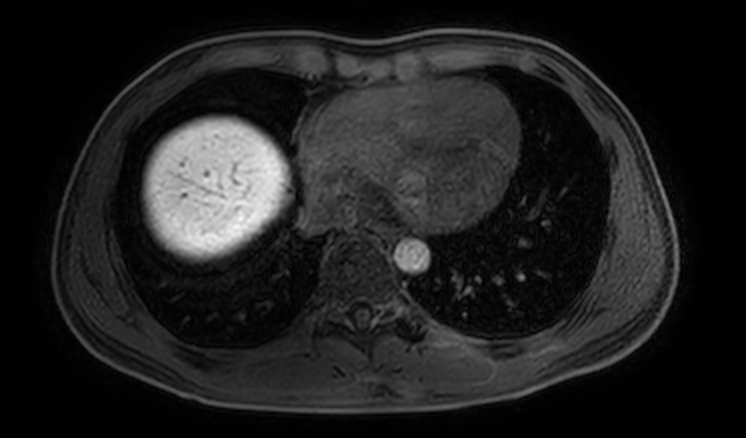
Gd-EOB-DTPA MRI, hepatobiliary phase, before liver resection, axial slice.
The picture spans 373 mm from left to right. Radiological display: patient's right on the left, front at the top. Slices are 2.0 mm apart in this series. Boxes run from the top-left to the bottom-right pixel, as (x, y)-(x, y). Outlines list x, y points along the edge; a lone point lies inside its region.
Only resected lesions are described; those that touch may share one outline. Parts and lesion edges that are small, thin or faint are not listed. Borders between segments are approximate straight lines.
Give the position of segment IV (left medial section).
Outline (210, 116) (225, 116) (245, 122) (263, 134) (279, 150) (287, 164) (289, 191) (280, 189) (269, 179) (260, 177) (259, 173) (178, 127).
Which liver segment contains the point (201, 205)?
Segment VIII (right anterior section, superior).
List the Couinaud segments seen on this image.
Segments IV and VIII.
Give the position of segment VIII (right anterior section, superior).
Outline (174, 126) (289, 192) (279, 219) (255, 243) (221, 259) (199, 261) (182, 259) (156, 245) (144, 215) (140, 182) (148, 154).
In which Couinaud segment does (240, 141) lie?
Segment IV (left medial section).